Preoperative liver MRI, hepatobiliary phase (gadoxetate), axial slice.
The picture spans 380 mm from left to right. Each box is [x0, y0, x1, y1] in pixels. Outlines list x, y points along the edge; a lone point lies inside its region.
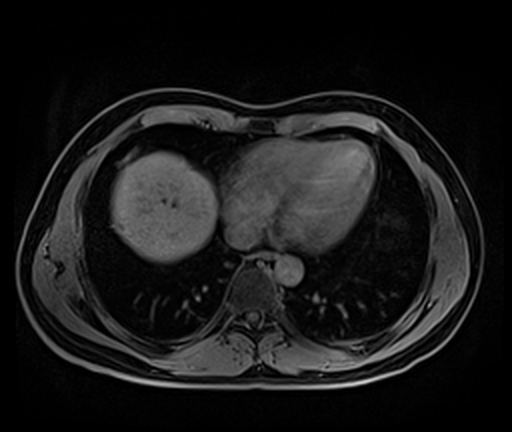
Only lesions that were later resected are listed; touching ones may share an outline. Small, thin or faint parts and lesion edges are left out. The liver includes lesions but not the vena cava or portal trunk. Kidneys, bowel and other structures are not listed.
Findings:
- Liver: [110, 154, 217, 263]
No lesion that was later resected is cut by this slice.